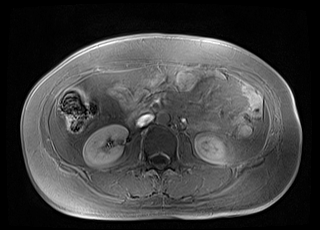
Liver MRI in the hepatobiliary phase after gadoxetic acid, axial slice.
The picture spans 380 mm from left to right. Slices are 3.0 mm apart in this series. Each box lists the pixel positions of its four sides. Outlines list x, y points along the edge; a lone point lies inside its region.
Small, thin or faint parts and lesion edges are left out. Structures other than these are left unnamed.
{"right back muscle group (paraspinal)": "(124, 185)", "left back muscle group (paraspinal)": "left=164, top=168, right=230, bottom=199"}